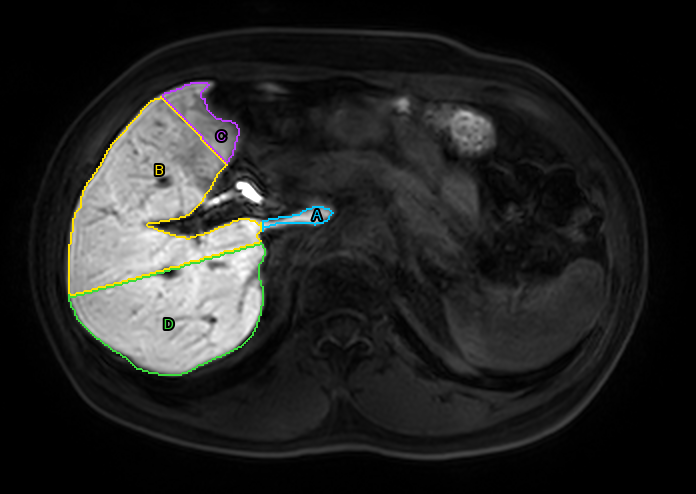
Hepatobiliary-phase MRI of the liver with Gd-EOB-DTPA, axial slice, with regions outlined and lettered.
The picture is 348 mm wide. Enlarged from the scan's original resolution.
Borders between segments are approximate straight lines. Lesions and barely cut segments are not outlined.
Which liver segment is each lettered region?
A: segment I
B: segment V
C: segment IV
D: segment VI